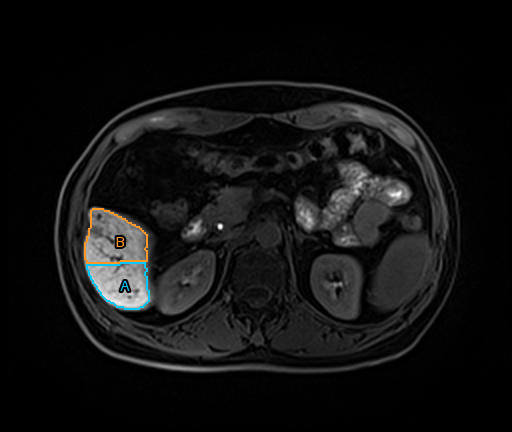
Hepatobiliary-phase MRI of the liver with Gd-EOB-DTPA, transverse slice, with lettered outlines.
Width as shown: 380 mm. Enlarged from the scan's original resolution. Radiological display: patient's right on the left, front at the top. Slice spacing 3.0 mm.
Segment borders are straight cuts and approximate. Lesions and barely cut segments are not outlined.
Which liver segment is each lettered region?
A: segment VI (right posterior section, inferior)
B: segment V (right anterior section, inferior)